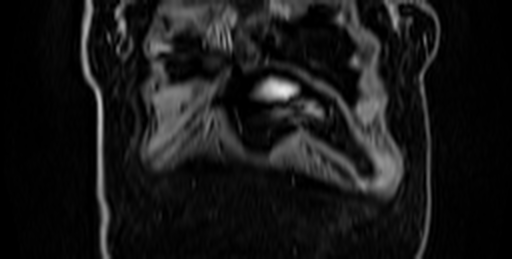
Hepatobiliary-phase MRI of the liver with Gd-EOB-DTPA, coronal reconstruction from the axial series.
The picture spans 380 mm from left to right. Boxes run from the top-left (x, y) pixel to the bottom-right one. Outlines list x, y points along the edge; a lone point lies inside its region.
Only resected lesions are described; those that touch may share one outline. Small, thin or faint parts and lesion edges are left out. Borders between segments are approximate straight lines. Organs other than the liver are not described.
Anatomy and findings:
- Segment III: outline 269,81 278,81 281,85 290,85 293,91 288,96 267,96 262,90
No resected lesion lies on this slice.